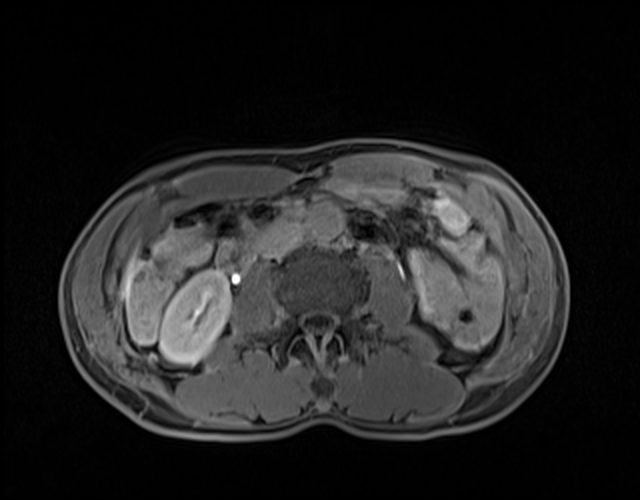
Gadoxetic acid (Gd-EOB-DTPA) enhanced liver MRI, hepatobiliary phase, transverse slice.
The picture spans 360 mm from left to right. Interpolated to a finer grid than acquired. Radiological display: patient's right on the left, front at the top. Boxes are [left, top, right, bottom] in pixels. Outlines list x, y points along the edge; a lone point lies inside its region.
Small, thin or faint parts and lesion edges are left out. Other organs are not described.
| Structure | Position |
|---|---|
| right paraspinal musculature | [176, 352, 311, 419] |
| left paraspinal musculature | [336, 348, 463, 417] |